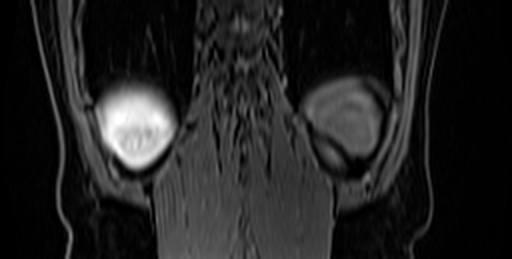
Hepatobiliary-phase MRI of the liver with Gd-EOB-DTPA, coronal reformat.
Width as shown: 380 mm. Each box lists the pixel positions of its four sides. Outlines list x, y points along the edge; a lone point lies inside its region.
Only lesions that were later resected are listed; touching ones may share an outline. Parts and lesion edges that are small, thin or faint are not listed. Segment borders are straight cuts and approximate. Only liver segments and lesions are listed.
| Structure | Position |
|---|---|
| segment 6 | outline (111, 109) (161, 110) (171, 130) (171, 136) (157, 156) (146, 165) (127, 165) (108, 144) (104, 130) |
| segment 7 | outline (129, 93) (146, 97) (153, 102) (155, 108) (114, 108) (114, 102) (119, 97) (126, 97) |
No resected lesion lies on this slice.